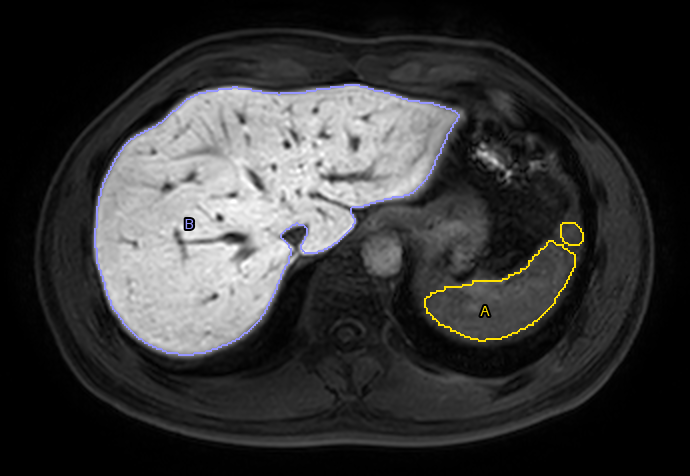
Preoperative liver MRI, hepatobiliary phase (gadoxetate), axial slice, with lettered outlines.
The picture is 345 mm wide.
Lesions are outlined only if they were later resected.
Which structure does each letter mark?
A: spleen
B: liver